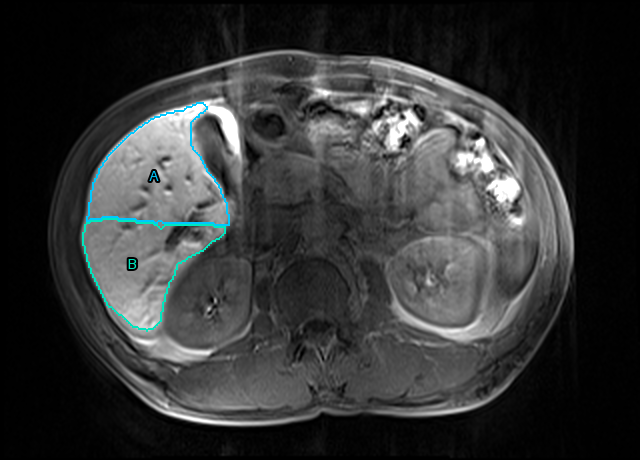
Gd-EOB-DTPA MRI, hepatobiliary phase, before liver resection, transverse slice, with regions outlined and lettered.
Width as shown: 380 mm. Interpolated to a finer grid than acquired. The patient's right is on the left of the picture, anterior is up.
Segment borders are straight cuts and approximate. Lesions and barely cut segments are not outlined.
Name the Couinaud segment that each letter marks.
A: S5
B: S6